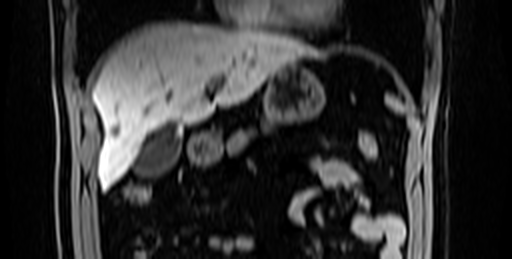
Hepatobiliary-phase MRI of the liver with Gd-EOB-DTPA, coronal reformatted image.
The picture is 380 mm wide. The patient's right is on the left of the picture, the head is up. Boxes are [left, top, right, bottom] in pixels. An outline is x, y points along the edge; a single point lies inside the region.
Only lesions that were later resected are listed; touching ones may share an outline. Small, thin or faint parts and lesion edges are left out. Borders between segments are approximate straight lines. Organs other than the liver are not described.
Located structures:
- S2: (258, 54)
- S3: (234, 91)
- S4: (194, 54)
- S5: (125, 132)
- S8: (132, 81)
- Lesion: [110, 125, 119, 137]; located in S5; 9 mm across on this slice; hypointense to the surrounding liver